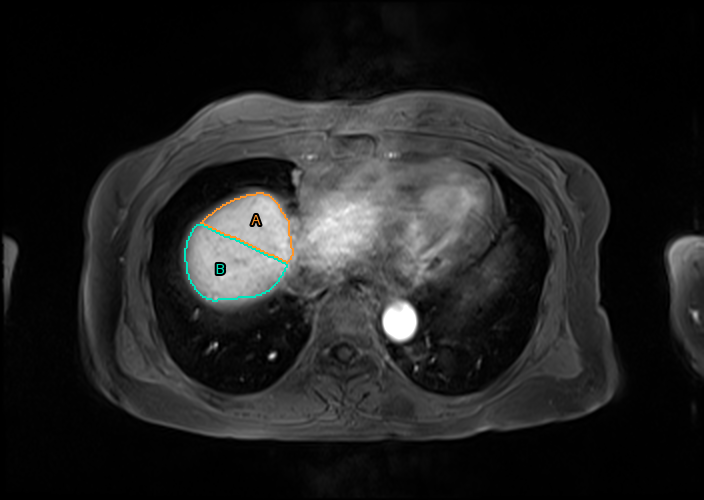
Gadoxetic acid (Gd-EOB-DTPA) enhanced liver MRI, hepatobiliary phase, axial slice, with regions outlined and lettered.
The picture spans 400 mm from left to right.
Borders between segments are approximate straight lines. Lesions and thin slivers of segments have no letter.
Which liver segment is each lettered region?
A: segment IV (left medial section)
B: segment VIII (right anterior section, superior)